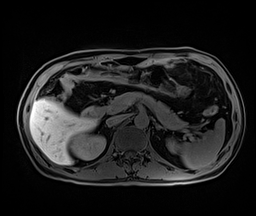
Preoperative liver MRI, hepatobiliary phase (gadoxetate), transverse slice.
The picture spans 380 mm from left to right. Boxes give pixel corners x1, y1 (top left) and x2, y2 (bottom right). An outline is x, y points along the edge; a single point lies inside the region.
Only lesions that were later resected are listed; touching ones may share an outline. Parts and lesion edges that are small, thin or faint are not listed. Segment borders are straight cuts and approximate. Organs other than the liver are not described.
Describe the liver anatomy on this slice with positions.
Segment 5 lies at (48, 119). Segment 6: (55, 148).
This slice passes through no resected lesion.